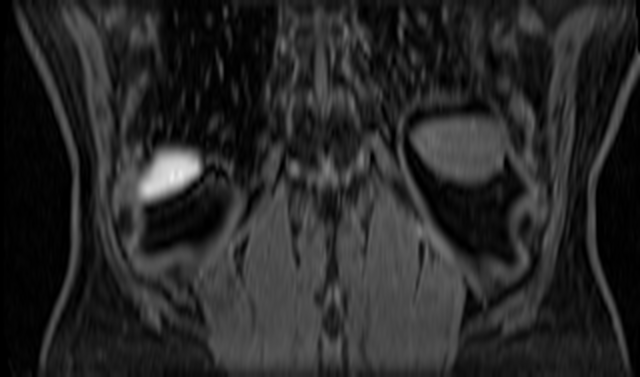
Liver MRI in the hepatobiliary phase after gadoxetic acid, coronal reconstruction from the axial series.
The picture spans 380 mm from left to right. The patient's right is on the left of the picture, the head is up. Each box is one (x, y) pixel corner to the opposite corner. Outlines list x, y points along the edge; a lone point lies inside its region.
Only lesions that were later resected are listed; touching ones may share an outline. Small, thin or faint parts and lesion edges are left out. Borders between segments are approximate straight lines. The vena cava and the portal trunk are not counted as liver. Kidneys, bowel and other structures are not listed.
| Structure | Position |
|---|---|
| liver | outline 157,153 201,154 199,175 191,178 189,187 185,189 184,193 171,193 168,199 142,198 142,195 138,192 138,184 144,181 149,165 158,165 160,163 160,160 156,157 |
| spleen | outline 441,118 502,118 495,128 505,142 503,169 493,170 484,182 447,182 444,176 437,176 414,145 418,139 414,131 423,124 438,124 |
No lesion that was later resected is cut by this slice.